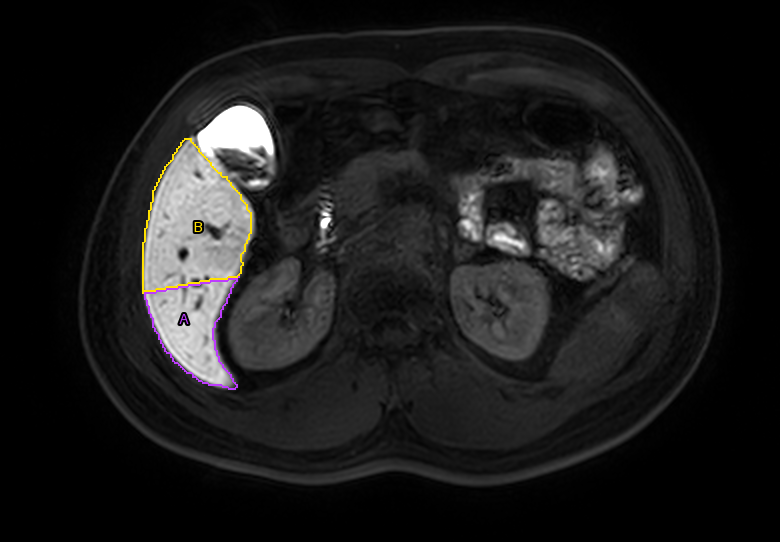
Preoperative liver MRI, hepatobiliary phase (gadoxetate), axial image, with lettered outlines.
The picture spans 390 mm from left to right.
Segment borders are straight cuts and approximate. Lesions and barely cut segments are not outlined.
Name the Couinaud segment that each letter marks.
A: Couinaud segment VI
B: Couinaud segment V